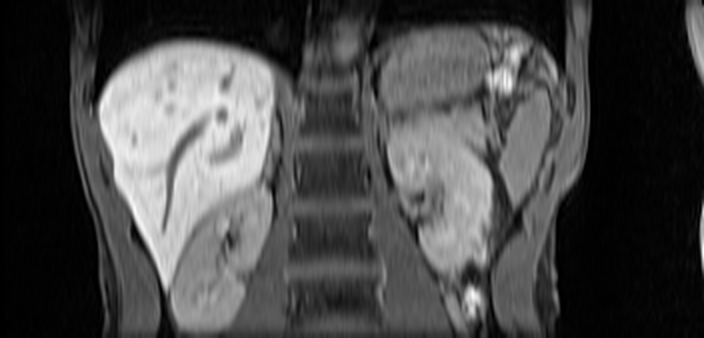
Gadoxetic acid (Gd-EOB-DTPA) enhanced liver MRI, hepatobiliary phase, coronal reformatted image.
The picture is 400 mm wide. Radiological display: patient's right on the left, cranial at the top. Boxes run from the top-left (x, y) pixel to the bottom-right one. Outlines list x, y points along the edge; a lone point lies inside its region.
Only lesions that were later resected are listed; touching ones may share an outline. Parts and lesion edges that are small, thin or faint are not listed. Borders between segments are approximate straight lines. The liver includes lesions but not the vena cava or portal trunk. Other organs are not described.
Liver: (100, 42) to (273, 284). The spleen is seen at (502, 95) to (549, 210).
No lesion that was later resected is cut by this slice.